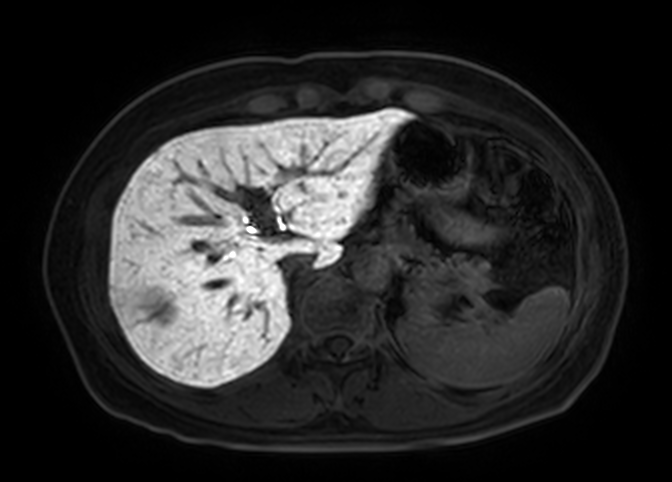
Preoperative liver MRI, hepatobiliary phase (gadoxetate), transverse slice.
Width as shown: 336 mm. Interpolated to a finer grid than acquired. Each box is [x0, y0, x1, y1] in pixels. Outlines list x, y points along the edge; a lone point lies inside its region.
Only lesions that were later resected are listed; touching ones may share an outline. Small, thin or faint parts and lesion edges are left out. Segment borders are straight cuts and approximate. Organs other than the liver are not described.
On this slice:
- Segment I: [276, 236, 343, 269]
- Segment III: [250, 108, 415, 239]
- Segment IV: outline 228,126 251,128 259,185 236,185 229,199 247,214 259,235 130,183 138,168 170,140 198,130
- Segment VII: outline 268,268 277,268 281,276 289,327 277,349 263,363 215,385 178,381 154,369 132,347 116,311
- Segment VIII: outline 128,184 271,240 279,254 275,267 114,307 110,293 112,218
- Lesion: [144, 288, 177, 325]; in segment VII with extension into segment VIII; longest diameter 20 mm here; darker than the surrounding parenchyma